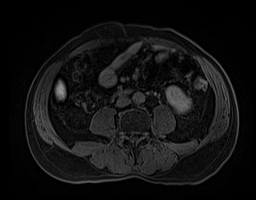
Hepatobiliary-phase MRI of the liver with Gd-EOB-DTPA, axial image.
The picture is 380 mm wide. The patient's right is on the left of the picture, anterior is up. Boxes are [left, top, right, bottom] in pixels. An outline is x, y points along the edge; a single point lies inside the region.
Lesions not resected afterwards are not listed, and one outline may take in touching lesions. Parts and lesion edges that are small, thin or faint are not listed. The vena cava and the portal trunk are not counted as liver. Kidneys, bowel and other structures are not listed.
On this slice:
- Liver: [57, 83, 63, 95]